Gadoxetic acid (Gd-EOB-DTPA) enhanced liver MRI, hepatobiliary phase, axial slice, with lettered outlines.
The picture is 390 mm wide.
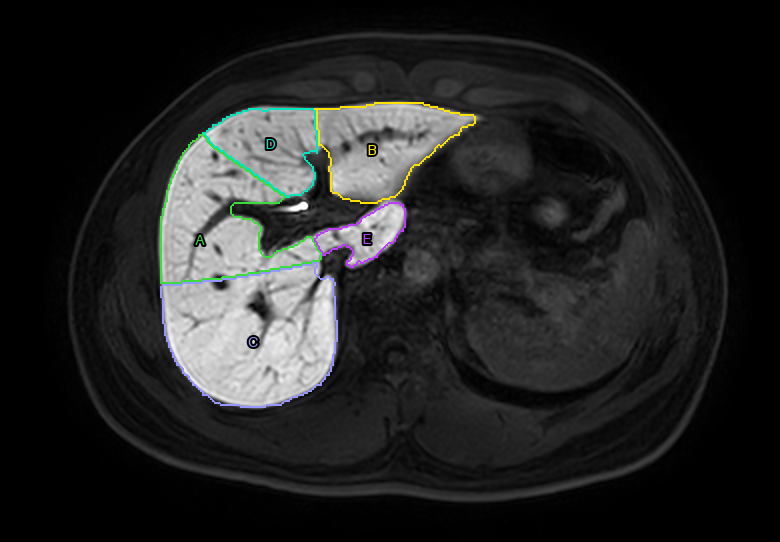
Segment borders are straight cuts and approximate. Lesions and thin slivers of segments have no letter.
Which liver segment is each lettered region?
A: segment 8
B: segment 3
C: segment 7
D: segment 4
E: segment 1